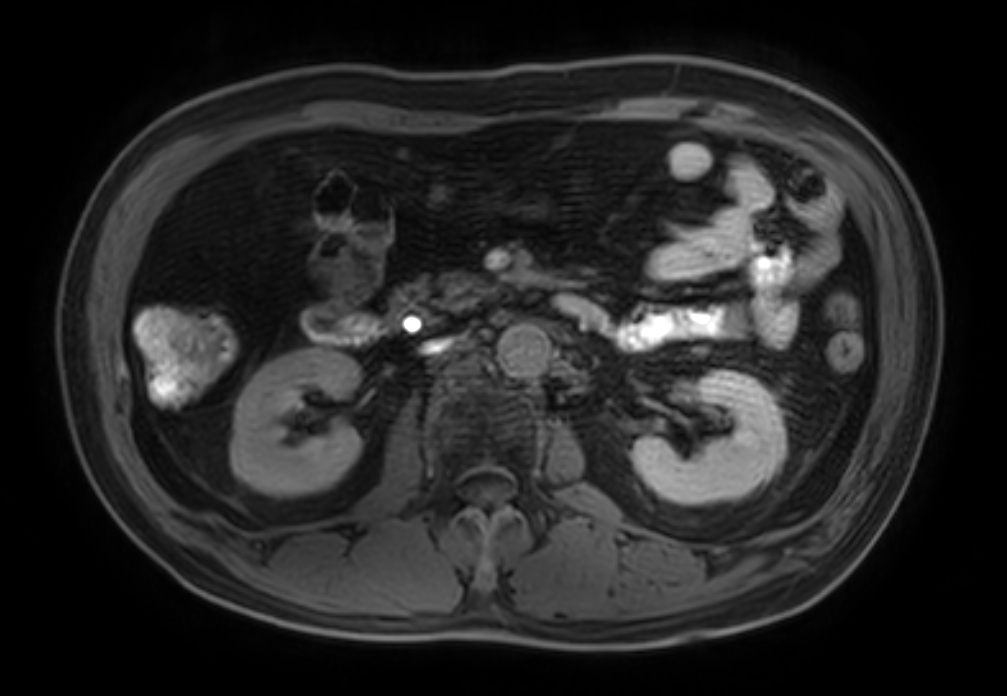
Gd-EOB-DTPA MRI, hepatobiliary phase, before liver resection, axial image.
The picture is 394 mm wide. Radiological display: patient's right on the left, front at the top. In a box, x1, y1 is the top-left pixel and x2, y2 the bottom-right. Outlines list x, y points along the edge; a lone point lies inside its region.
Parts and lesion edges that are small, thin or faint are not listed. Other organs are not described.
Anatomy and findings:
- Right paraspinal muscle group: outline 424,512 432,512 429,531 434,537 464,524 477,541 476,561 462,579 462,600 447,611 335,608 301,600 273,582 270,562 285,543 309,534 339,534 356,545 388,519 407,521
- Left paraspinal muscle group: outline 564,519 584,519 631,541 657,541 690,551 707,563 707,586 676,605 643,613 570,617 528,613 517,602 512,574 501,560 501,542 511,529 527,526 542,545 551,528